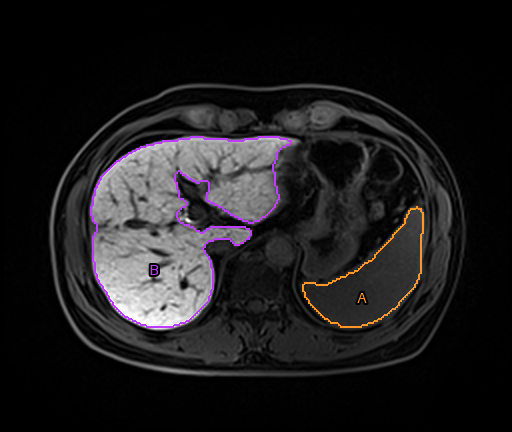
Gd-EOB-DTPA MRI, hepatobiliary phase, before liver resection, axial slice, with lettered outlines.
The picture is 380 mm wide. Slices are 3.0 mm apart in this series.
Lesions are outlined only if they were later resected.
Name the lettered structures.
A: spleen
B: liver